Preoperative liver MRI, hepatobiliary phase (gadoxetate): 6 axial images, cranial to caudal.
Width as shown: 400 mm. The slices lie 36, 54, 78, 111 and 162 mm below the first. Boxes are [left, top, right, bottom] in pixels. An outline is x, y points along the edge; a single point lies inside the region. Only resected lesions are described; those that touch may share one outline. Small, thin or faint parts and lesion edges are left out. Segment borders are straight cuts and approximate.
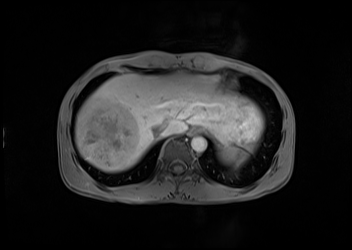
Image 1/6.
Cuts segments I, II, IV, VII and VIII. Lesion at [81, 102, 138, 161], located in segment VII, longest diameter 71 mm here.
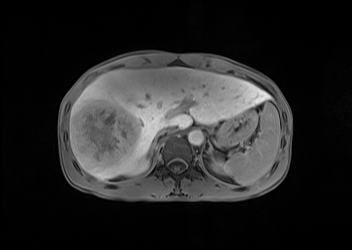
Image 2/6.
Cuts segments I, II, IV, VII and VIII. Lesion at [71, 98, 142, 164], located in segment VII, longest diameter 81 mm here, hypointense relative to the liver.
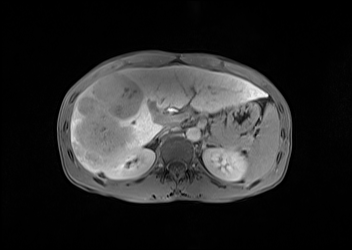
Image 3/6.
Cuts segments III, IV, V and VI. Lesion at [72, 72, 143, 162], lying in segment VI, extending into segment V, 110 mm across on this slice, hypointense relative to the liver.
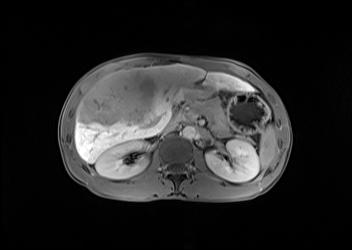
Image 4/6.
Cuts segments III, IV, V and VI. Lesion at [78, 69, 158, 124], in segments IV, V and VI, longest diameter 98 mm here, darker than the surrounding parenchyma.
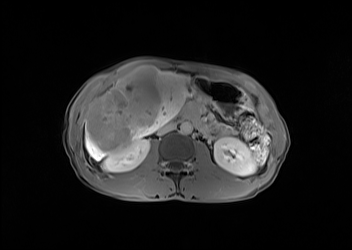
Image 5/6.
Cuts segments IV, V and VI. Lesion at [87, 66, 164, 152], located in segments IV, V and VI, measuring 113 mm on this slice, hypointense to the surrounding liver.
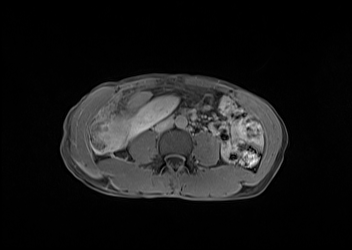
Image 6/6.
Cuts segments IV, V and VI.
Summary: lesion in segments V, VI and VII, up to 116 mm across; later resected.